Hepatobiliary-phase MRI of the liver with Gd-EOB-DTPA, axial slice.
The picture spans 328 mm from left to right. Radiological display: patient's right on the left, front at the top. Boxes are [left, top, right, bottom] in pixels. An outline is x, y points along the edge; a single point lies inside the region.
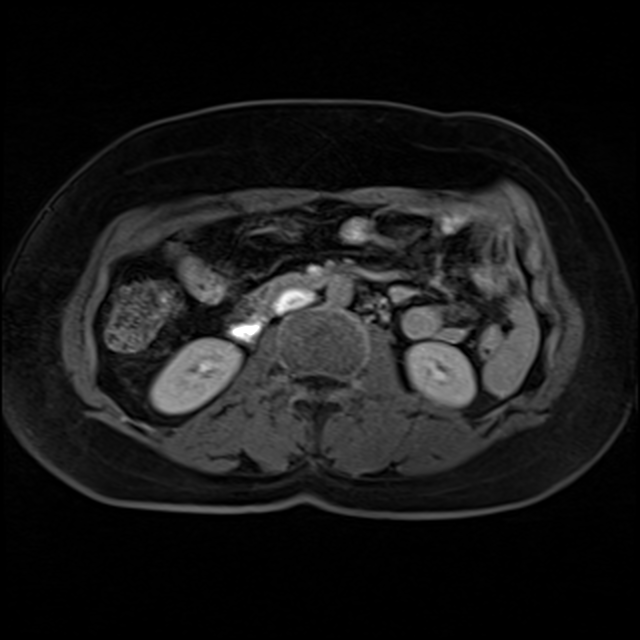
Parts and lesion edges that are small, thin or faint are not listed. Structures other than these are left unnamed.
The right back muscle group (paraspinal) occupies outline 254,404 265,406 268,414 281,410 301,426 303,443 295,455 285,454 283,469 260,467 242,447 225,456 235,467 222,471 200,465 166,443 168,434 178,428. The left back muscle group (paraspinal) is seen at outline 360,410 377,410 406,420 465,422 471,428 471,439 453,459 421,471 396,471 396,464 388,463 373,473 352,475 334,467 320,449 320,432 326,422 355,418.